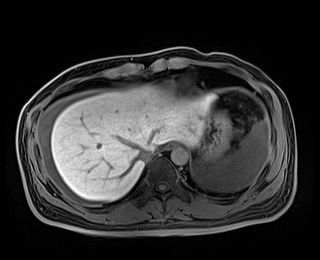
Hepatobiliary-phase MRI of the liver with Gd-EOB-DTPA, axial slice.
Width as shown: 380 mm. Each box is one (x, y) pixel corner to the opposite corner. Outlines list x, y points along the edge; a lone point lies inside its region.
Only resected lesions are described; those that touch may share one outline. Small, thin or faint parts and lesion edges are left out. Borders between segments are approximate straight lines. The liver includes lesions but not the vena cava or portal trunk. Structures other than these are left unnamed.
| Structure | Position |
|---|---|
| liver | (51, 86) to (214, 200) |
No lesion that was later resected is cut by this slice.